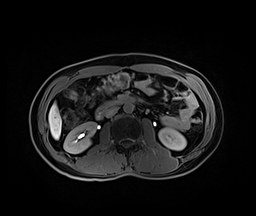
Gd-EOB-DTPA MRI, hepatobiliary phase, before liver resection, axial slice.
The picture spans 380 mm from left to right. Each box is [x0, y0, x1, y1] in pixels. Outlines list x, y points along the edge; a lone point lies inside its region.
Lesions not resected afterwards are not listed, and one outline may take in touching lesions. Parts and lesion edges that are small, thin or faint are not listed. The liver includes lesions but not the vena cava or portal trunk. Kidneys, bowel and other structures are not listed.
Liver: outline 53,104 55,104 61,120 60,133 58,138 55,138 53,136 49,122 49,113. The right paraspinal musculature occupies outline 106,152 120,153 125,156 125,161 122,164 118,172 84,171 79,169 75,164 75,161 84,156. The left paraspinal musculature lies at outline 151,148 155,148 159,152 175,158 177,160 177,166 174,169 165,172 146,172 136,169 135,166 133,165 133,160 131,158 131,156 135,152 142,152 145,150 150,150.